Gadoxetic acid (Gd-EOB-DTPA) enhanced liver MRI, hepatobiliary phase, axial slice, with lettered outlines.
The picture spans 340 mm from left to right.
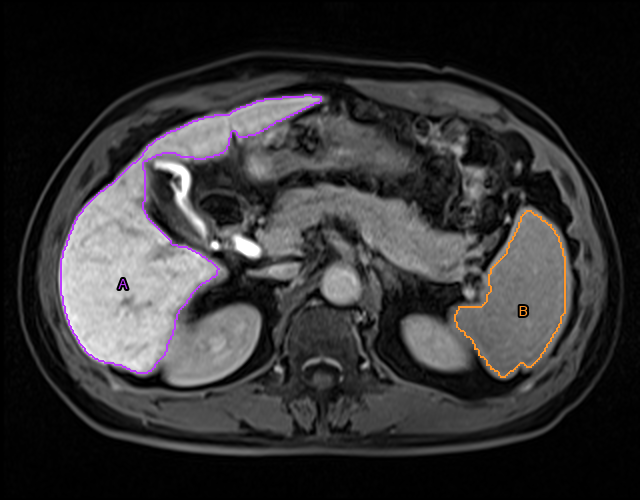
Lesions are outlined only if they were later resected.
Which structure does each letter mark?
A: liver
B: spleen